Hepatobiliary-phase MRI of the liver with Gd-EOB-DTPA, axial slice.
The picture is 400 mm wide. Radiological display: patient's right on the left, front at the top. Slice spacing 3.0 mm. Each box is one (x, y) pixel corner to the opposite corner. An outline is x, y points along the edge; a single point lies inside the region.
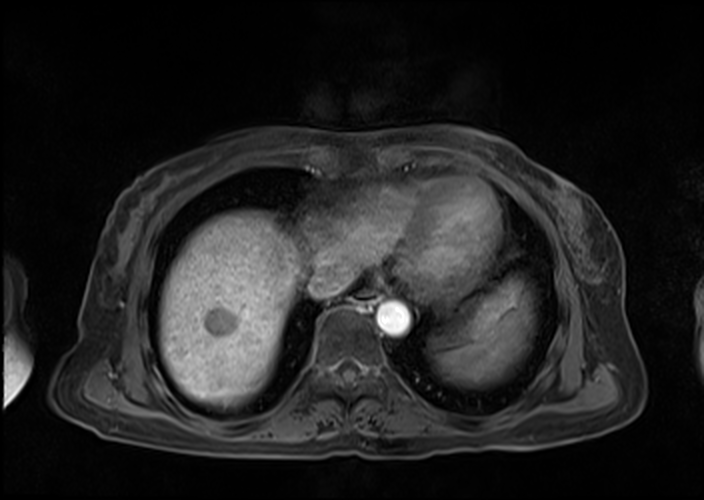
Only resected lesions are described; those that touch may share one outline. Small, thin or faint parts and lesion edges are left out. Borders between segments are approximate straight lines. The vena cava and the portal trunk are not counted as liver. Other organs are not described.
The liver is seen at (162, 216) to (297, 401). The spleen lies at outline 520,306 529,306 531,325 517,357 503,375 487,383 478,383 444,369 438,363 440,358 449,358 497,340 498,334 512,323. The liver lesion occupies (204, 308) to (239, 335), lying in segment VII, 20 mm across on this slice, darker than the surrounding parenchyma.